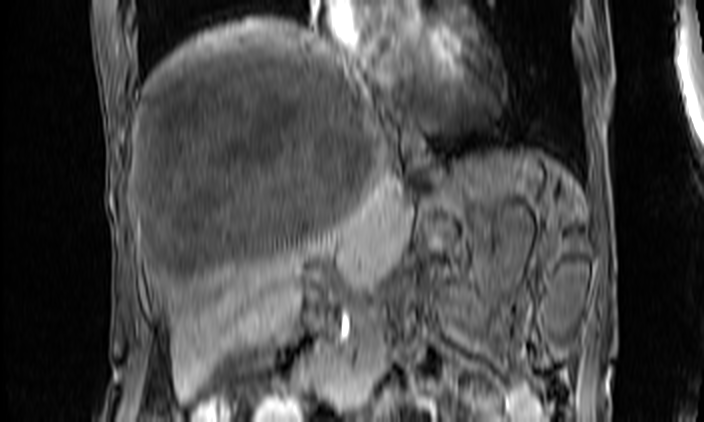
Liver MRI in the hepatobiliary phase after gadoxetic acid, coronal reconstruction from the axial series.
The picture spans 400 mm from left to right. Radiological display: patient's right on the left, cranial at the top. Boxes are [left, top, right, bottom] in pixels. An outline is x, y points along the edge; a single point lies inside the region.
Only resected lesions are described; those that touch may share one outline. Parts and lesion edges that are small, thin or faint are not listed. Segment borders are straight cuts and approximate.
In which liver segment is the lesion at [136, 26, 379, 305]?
Segment VIII.
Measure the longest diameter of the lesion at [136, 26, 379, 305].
About 173 mm.
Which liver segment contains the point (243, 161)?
Segment VIII.
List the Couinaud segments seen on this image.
Segments I, II, IV, V and VIII.
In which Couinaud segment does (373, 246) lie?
Segment I.